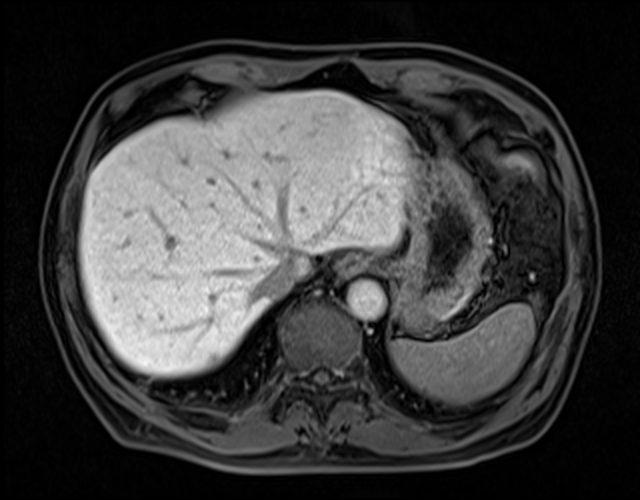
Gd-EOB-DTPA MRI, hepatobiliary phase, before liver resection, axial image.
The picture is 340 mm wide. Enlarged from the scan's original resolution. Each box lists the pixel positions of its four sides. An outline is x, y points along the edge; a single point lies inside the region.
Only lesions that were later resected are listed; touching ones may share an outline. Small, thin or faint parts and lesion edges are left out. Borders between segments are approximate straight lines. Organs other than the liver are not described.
S1 occupies outline (292, 254) (309, 254) (310, 256) (313, 256) (315, 258) (315, 267) (313, 268) (313, 271) (305, 277) (296, 277) (292, 268) (288, 265) (288, 262) (292, 259). S2 is seen at outline (312, 88) (335, 88) (360, 102) (373, 104) (393, 114) (409, 130) (415, 143) (399, 200) (403, 231) (395, 245) (379, 249) (344, 245) (319, 255) (290, 255) (278, 98) (286, 92). S4: outline (256, 98) (277, 98) (279, 106) (289, 234) (289, 255) (281, 259) (112, 153) (128, 136) (160, 118) (178, 114) (215, 118). S7 is seen at outline (136, 272) (275, 273) (257, 292) (260, 298) (267, 298) (267, 305) (245, 328) (221, 363) (183, 373) (152, 373) (130, 365) (112, 349) (94, 319) (82, 285) (82, 274). S8 occupies outline (110, 152) (277, 256) (281, 260) (277, 271) (80, 273) (80, 210) (92, 166) (102, 154) (107, 156). The hepatic lesion lies at outline (214, 350) (221, 352) (221, 355) (223, 356) (221, 363) (218, 363) (217, 365) (210, 363) (210, 360) (208, 359) (210, 352) (213, 352), lying in S7, 8 mm across on this slice, darker than the surrounding parenchyma.